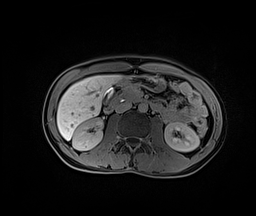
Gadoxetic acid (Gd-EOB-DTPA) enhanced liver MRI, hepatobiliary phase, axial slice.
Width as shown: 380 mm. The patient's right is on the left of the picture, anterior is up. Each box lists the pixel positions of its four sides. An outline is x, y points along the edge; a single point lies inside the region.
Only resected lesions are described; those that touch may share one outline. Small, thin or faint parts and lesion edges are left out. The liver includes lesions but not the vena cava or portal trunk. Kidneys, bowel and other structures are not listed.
{"liver": "outline (109, 75) (117, 75) (119, 76) (119, 78) (110, 85) (107, 86) (104, 90) (98, 113) (80, 122) (72, 132) (70, 138) (66, 139) (60, 132) (57, 122) (59, 104) (63, 95) (72, 85) (86, 78)", "right back muscle group (paraspinal)": "left=82, top=147, right=130, bottom=169", "left back muscle group (paraspinal)": "left=136, top=152, right=187, bottom=172"}
No resected lesion lies on this slice.